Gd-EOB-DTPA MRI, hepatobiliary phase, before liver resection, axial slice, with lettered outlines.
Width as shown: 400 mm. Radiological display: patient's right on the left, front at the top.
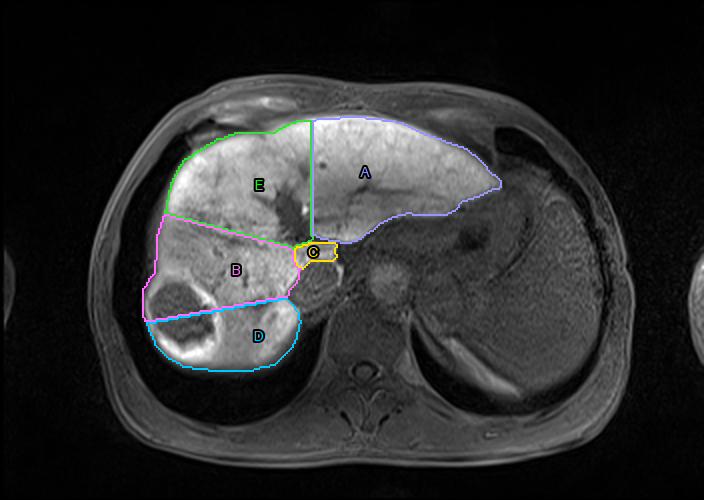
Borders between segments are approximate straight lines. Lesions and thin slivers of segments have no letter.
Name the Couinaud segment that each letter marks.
A: segment 2
B: segment 8
C: segment 1
D: segment 7
E: segment 4